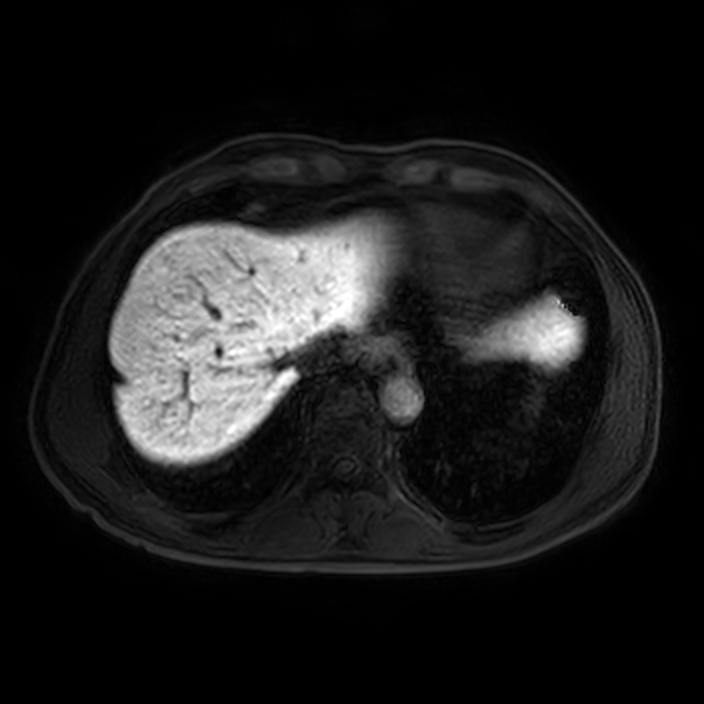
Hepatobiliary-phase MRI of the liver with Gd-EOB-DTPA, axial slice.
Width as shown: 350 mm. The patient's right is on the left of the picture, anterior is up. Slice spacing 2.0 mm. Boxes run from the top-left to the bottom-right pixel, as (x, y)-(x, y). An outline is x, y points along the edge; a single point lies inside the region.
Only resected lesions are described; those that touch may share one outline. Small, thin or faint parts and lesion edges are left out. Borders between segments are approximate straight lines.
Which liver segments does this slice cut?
Segments II, IV, VII and VIII.
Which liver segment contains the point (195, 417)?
Segment VII.